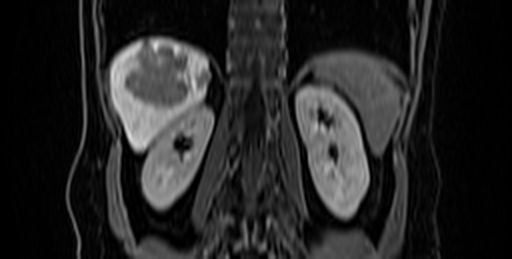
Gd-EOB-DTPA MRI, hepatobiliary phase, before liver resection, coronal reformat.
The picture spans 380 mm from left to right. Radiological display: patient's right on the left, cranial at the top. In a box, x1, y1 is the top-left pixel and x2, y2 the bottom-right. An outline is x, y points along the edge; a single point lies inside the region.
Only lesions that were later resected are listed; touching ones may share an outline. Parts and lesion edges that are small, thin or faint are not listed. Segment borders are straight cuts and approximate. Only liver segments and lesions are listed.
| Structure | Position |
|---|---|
| Couinaud segment VI | outline 112,73 204,73 209,79 199,104 193,104 191,108 169,120 147,142 144,149 135,149 128,140 124,122 112,99 |
| Couinaud segment VII | outline 143,36 164,36 166,40 174,40 177,45 189,45 191,49 197,49 199,53 203,53 207,61 209,76 204,72 112,72 112,65 118,53 134,45 |
| hepatic lesion | outline 143,40 173,45 176,56 176,45 189,45 189,71 183,79 191,82 191,91 185,104 154,108 133,100 124,87 130,71 126,65 138,63 and outline 200,69 207,69 209,79 204,88 195,88 194,82; lying in Couinaud segments VI and VII; measuring 58 mm on this slice (largest piece); hypointense relative to the liver |